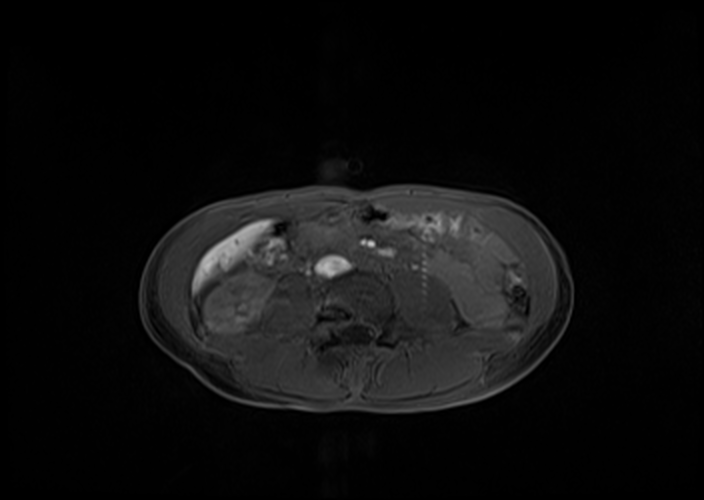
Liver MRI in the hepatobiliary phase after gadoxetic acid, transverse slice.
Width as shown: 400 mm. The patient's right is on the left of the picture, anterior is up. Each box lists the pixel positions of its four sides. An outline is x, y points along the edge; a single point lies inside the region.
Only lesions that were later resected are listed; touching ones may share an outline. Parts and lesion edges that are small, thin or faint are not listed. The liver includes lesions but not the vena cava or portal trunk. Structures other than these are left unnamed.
Liver: outline (262, 220) (267, 220) (269, 227) (260, 231) (255, 239) (244, 245) (225, 267) (220, 267) (216, 263) (209, 277) (206, 277) (199, 284) (195, 295) (192, 297) (190, 290) (192, 289) (192, 280) (198, 262) (201, 262) (202, 258) (222, 240) (237, 234) (246, 226). Right back muscle group (paraspinal): (282, 369). The left back muscle group (paraspinal) lies at (448, 364).
No resected lesion lies on this slice.